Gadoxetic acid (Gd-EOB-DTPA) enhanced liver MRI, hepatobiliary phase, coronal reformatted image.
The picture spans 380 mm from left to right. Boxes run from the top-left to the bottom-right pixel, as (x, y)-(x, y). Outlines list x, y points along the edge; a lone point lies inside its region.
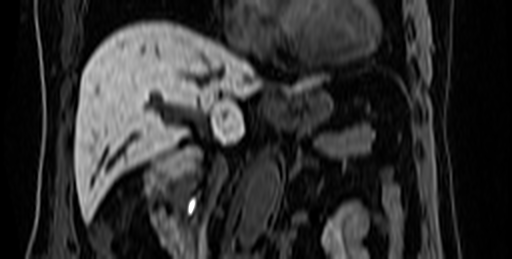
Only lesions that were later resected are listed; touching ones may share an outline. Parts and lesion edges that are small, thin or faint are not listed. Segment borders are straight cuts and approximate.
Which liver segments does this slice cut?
Segments I, II, III, IV, V and VIII.
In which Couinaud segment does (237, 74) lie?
Segment II.
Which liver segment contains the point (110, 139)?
Segment V.